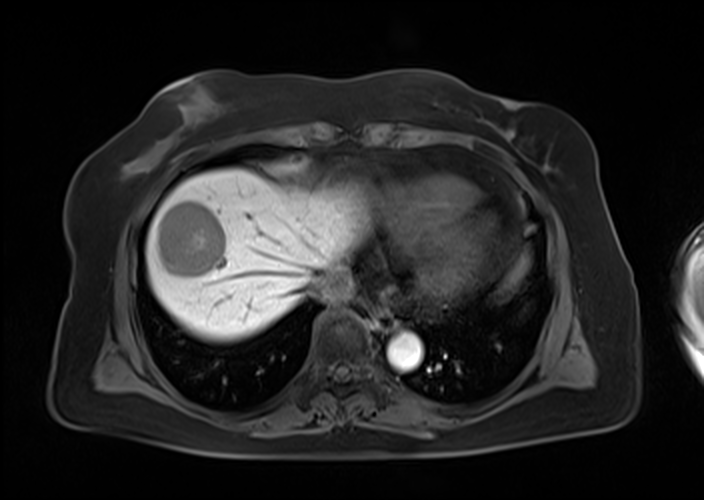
Gadoxetic acid (Gd-EOB-DTPA) enhanced liver MRI, hepatobiliary phase, transverse slice.
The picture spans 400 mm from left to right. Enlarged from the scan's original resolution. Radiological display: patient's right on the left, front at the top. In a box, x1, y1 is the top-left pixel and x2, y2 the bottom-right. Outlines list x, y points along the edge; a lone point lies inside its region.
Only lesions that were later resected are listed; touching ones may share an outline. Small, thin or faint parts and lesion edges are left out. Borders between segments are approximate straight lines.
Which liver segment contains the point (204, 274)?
Couinaud segment VIII.
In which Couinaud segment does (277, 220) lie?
Couinaud segment IV.
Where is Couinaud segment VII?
Outline 292,298 295,298 295,301 289,309 251,333 231,339 216,339 194,331.
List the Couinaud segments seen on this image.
Couinaud segments II, IV, VII and VIII.
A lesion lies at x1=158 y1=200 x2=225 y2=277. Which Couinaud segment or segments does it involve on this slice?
Couinaud segment VIII.
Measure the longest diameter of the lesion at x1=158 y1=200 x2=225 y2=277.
About 45 mm.
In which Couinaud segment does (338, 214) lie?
Couinaud segment II.
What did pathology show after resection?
Hepatocellular carcinoma.